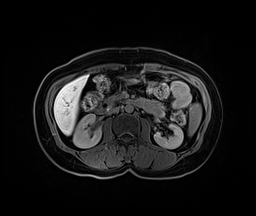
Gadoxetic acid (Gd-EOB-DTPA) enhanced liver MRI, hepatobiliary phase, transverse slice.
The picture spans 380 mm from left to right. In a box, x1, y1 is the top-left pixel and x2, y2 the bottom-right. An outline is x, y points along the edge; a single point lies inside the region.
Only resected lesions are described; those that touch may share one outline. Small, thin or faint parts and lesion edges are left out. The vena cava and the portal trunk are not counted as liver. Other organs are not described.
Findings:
- Liver: x1=54 y1=76 x2=87 y2=134
- Spleen: x1=189 y1=104 x2=200 y2=134
- Right paraspinal musculature: x1=81 y1=146 x2=125 y2=167
- Left paraspinal musculature: x1=130 y1=146 x2=175 y2=168